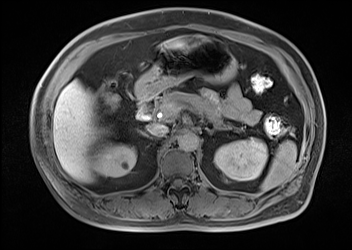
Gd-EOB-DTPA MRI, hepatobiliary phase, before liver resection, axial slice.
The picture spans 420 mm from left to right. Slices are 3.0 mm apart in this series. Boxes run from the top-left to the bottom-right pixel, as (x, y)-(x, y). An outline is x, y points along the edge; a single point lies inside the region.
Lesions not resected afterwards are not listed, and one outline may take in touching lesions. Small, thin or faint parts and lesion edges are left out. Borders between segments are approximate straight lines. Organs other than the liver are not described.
On this slice:
- Couinaud segment V: (54, 80)-(93, 134)
- Couinaud segment VI: (54, 129)-(92, 181)
No resected lesion lies on this slice.